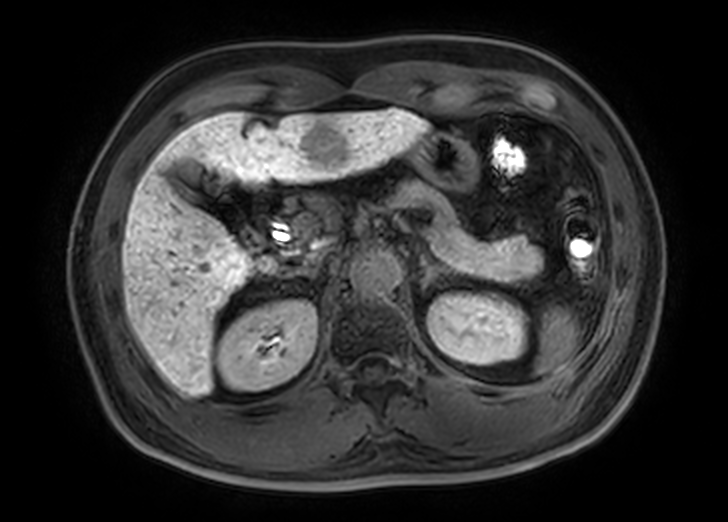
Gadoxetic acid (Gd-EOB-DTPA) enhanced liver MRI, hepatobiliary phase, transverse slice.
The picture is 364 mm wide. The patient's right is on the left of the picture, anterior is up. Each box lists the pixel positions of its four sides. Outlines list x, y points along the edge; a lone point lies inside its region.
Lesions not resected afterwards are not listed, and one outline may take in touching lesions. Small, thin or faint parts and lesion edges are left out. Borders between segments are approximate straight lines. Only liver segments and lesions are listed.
{"segment 3": "left=242, top=108, right=425, bottom=181", "segment 4": "outline (220, 114) (241, 116) (241, 135) (247, 138) (253, 155) (267, 172) (263, 179) (242, 179) (195, 157) (172, 159) (164, 149) (194, 124)", "segment 5": "outline (164, 150) (171, 161) (163, 166) (161, 175) (171, 191) (188, 206) (217, 220) (249, 258) (249, 267) (124, 279) (122, 244) (130, 204) (142, 176)", "segment 6": "left=124, top=268, right=249, bottom=395", "liver lesion": "left=300, top=122, right=349, bottom=169; located in segment 3; measuring 26 mm on this slice; darker than the surrounding parenchyma"}